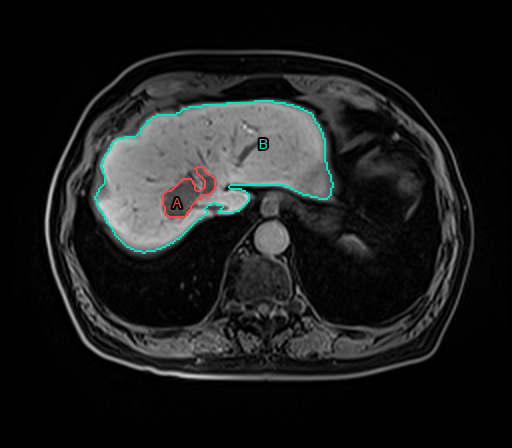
Liver MRI in the hepatobiliary phase after gadoxetic acid, axial slice, with regions outlined and lettered.
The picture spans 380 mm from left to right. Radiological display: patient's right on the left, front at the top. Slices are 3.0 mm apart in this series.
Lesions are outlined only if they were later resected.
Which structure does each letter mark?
A: liver lesion (later resected)
B: liver